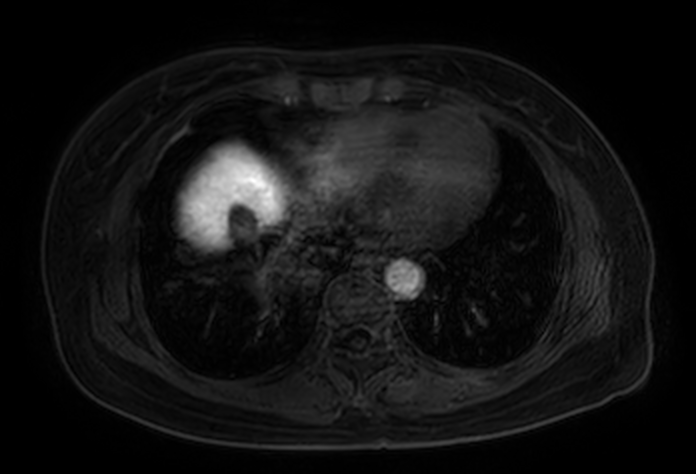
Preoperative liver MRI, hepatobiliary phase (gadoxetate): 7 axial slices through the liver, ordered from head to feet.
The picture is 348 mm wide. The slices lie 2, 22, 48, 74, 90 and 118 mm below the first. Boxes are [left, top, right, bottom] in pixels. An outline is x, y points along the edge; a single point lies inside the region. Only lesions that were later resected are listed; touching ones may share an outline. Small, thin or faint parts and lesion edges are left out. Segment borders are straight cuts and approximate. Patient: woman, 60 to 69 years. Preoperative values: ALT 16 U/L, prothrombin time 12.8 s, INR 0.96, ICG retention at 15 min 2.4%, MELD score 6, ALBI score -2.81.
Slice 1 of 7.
Cuts Couinaud segments IV and VIII. Focal liver lesion at [228, 202, 259, 243], lying in Couinaud segment VIII, extending into Couinaud segment IV, 21 mm across on this slice, hypointense to the surrounding liver.
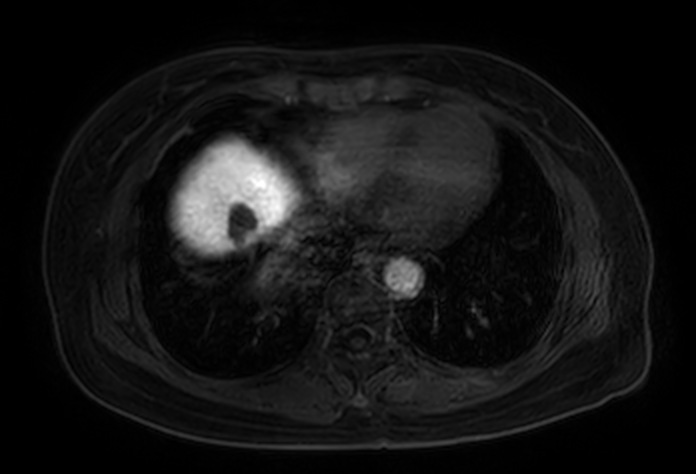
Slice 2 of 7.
Cuts Couinaud segments IV and VIII. Focal liver lesion at [228, 202, 259, 245], lying in Couinaud segment VIII, extending into Couinaud segment IV, 22 mm across on this slice, hypointense to the surrounding liver.
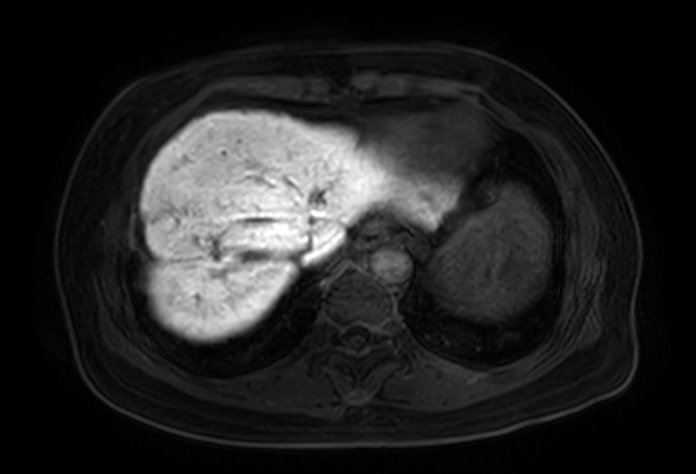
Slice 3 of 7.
Cuts Couinaud segments I, II, IV, VII and VIII.
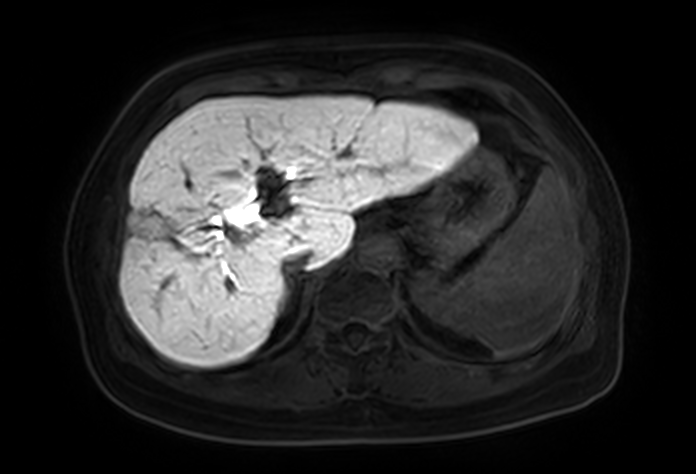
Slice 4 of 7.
Cuts Couinaud segments I, III, IV, V and VI.
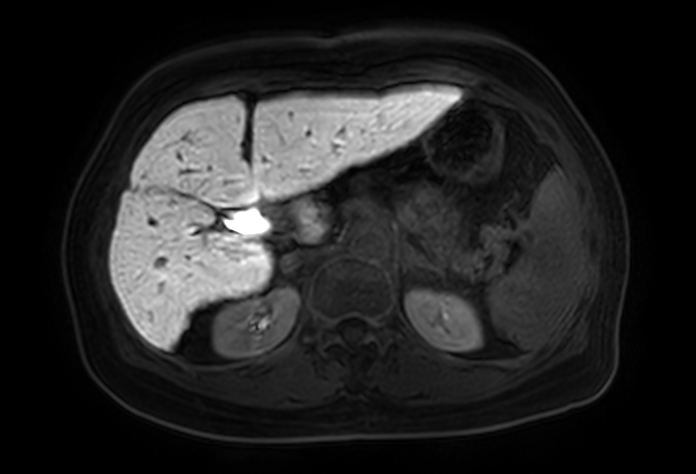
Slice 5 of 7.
Cuts Couinaud segments III, IV, V and VI.
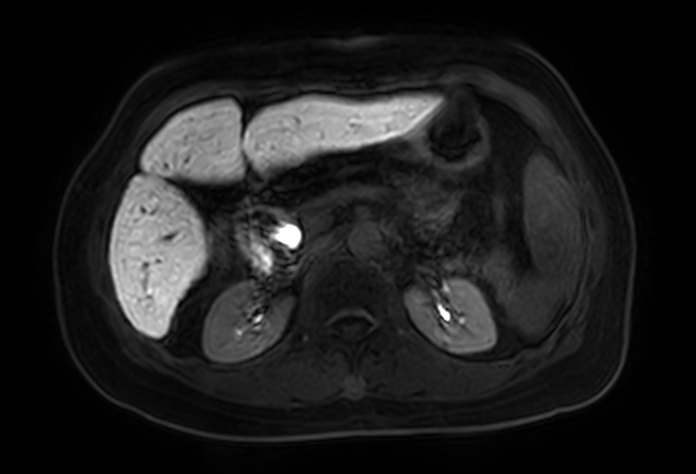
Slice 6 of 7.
Cuts Couinaud segments III, IV, V and VI.
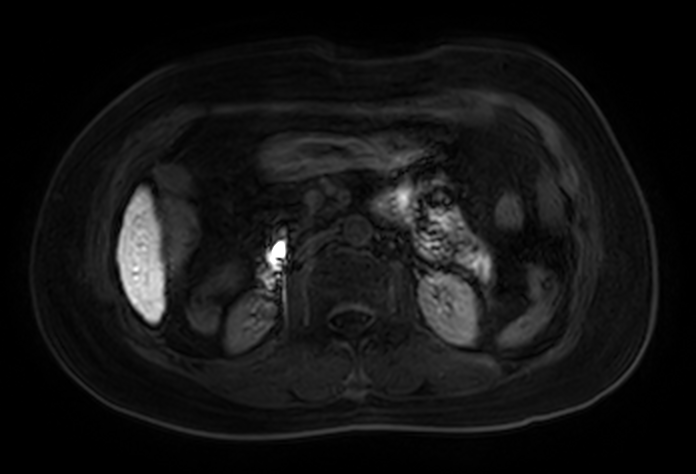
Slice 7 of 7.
Cuts the liver.
Impression: focal liver lesion in Couinaud segment VIII, partly also Couinaud segment IV, up to 22 mm across; later resected. Pathology after resection: hepatocellular carcinoma. Pathology of the surrounding liver: fibrosis or cirrhosis.
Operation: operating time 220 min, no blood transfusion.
No post-hepatectomy liver failure of grade B or C was recorded.